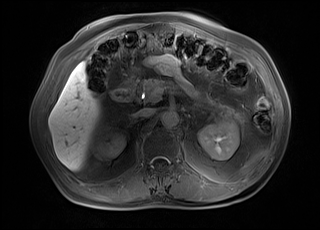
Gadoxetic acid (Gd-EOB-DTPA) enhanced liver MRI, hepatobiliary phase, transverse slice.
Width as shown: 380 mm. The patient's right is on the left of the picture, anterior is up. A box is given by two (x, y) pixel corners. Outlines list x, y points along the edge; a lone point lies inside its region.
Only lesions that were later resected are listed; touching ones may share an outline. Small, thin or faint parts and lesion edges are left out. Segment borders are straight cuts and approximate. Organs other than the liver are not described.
{"S5": "(50, 63)-(99, 117)", "S6": "(48, 116)-(96, 170)"}